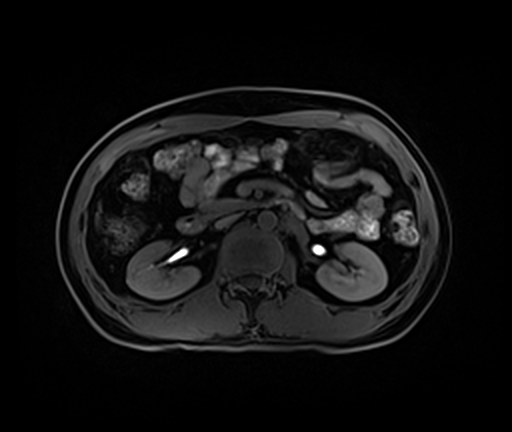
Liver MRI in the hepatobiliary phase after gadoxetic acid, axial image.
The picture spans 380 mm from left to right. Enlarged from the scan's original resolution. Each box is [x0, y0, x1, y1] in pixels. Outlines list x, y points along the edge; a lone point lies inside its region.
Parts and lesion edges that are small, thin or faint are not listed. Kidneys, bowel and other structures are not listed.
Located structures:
- Right back muscle group (paraspinal): outline 210,286 217,286 218,290 229,294 232,300 241,300 245,304 245,319 237,333 150,333 134,319 134,312 165,312 177,308 180,304 199,296
- Left back muscle group (paraspinal): outline 288,294 301,296 312,304 323,306 330,314 371,312 375,314 375,323 371,327 351,335 280,335 279,333 272,333 270,328 266,327 256,315 258,304 266,298 283,300